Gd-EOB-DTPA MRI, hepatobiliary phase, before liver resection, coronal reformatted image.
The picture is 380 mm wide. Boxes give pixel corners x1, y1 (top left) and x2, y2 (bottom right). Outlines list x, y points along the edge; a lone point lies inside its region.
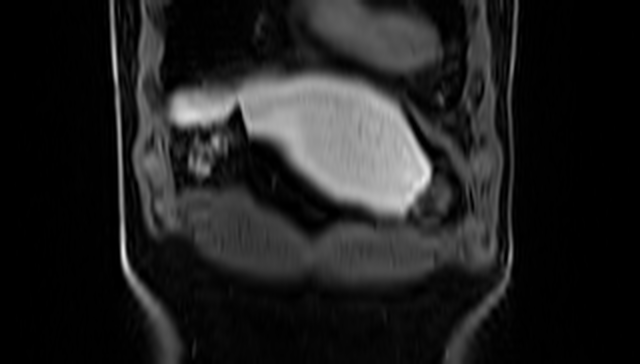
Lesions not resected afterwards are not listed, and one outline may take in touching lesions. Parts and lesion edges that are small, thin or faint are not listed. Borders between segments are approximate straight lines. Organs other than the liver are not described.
{"segment II (left lateral section, superior)": "outline 296,71 336,71 339,76 352,76 355,81 368,81 399,110 258,110 259,106 274,101 294,84", "segment III (left lateral section, inferior)": "x1=242 y1=111 x2=435 y2=221", "segment IV (left medial section)": "outline 281,71 295,71 293,84 274,100 259,105 250,115 233,110 226,120 211,120 209,125 178,125 174,119 178,102 191,91 195,96 228,96 235,81 278,76"}
No lesion that was later resected is cut by this slice.